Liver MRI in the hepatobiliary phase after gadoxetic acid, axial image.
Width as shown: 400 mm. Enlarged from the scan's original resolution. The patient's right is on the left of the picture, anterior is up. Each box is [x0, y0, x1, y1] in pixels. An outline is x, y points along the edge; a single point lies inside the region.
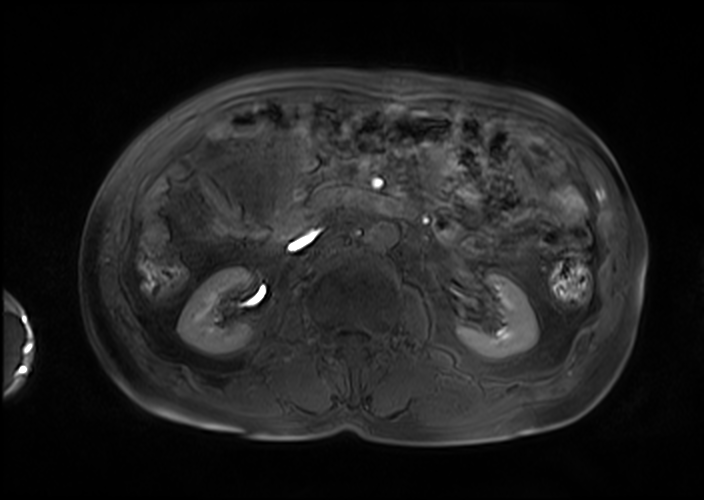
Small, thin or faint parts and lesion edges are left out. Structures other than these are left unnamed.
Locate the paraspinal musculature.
Right paraspinal musculature: (304, 383). The left paraspinal musculature is seen at (429, 395).